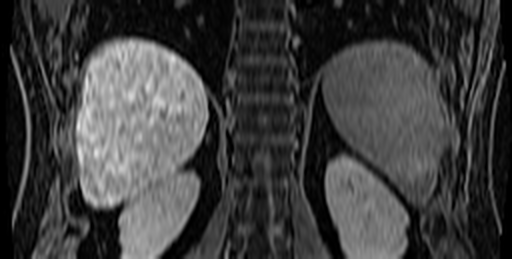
Gadoxetic acid (Gd-EOB-DTPA) enhanced liver MRI, hepatobiliary phase, coronal reformatted image.
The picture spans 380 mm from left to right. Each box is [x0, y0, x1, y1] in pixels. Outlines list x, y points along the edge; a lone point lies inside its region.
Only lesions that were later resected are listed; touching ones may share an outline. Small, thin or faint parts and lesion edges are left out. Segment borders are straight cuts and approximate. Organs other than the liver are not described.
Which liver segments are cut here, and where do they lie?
Segment 6 lies at (124, 143). Segment 7 is seen at (123, 68).
No resected lesion lies on this slice.